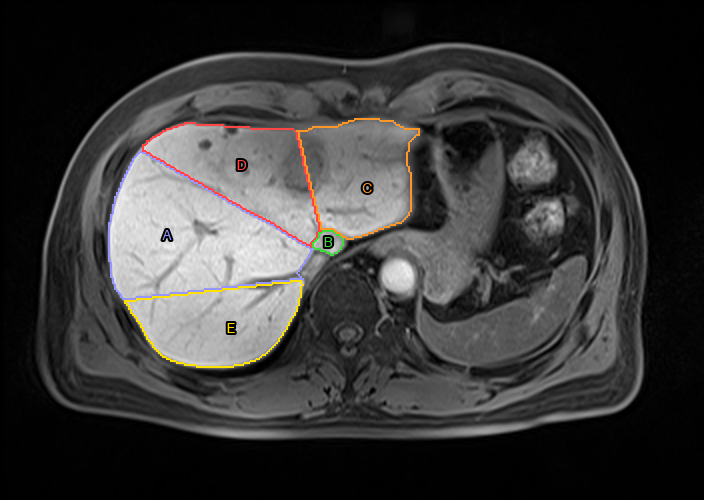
Gadoxetic acid (Gd-EOB-DTPA) enhanced liver MRI, hepatobiliary phase, axial image, with regions outlined and lettered.
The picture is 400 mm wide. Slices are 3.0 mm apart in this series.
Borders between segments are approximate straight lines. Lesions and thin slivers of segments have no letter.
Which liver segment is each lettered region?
A: segment 8
B: segment 1
C: segment 2
D: segment 4
E: segment 7